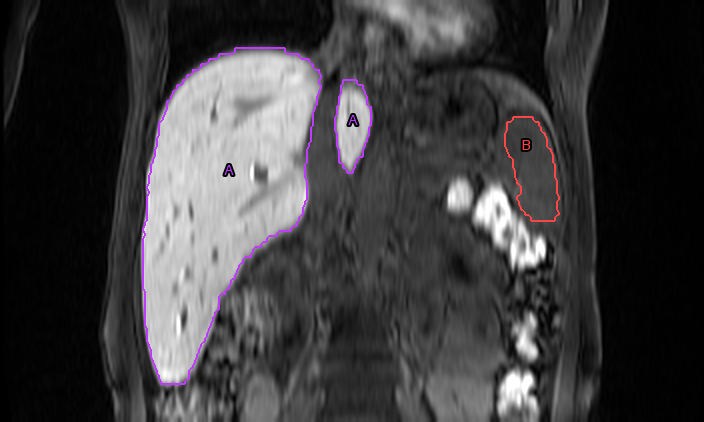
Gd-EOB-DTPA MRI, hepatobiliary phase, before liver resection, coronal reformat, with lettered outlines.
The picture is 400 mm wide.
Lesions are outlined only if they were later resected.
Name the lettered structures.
A: liver
B: spleen